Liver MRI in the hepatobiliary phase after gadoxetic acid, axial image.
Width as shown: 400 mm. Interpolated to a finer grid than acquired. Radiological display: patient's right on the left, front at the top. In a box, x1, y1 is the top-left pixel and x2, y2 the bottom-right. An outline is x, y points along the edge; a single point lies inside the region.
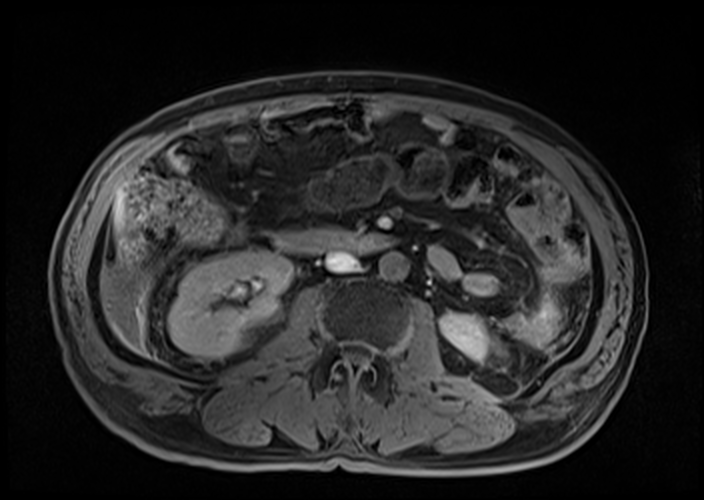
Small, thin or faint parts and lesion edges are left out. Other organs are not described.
{"right paraspinal muscle group (erector spinae)": "outline 290,376 303,380 310,396 327,388 335,402 331,433 325,437 316,433 311,449 296,443 277,427 265,430 267,441 261,445 222,443 204,433 200,414 212,398 236,388 251,388", "left paraspinal muscle group (erector spinae)": "outline 396,394 404,398 423,396 438,402 491,406 505,416 511,427 489,447 440,451 428,439 386,455 375,441 362,441 354,406 362,396 369,396 373,398 372,404 385,408 398,397"}